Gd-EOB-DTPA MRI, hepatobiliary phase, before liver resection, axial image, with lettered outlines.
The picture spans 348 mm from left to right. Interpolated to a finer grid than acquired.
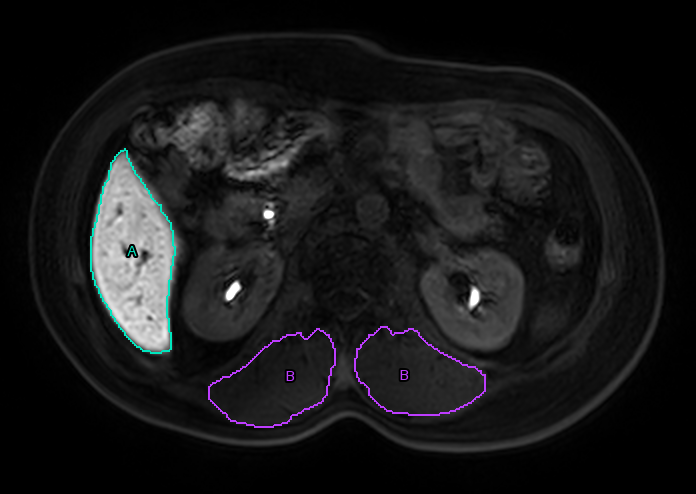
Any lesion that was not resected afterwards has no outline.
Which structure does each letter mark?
A: liver
B: paraspinal muscle group (erector spinae)